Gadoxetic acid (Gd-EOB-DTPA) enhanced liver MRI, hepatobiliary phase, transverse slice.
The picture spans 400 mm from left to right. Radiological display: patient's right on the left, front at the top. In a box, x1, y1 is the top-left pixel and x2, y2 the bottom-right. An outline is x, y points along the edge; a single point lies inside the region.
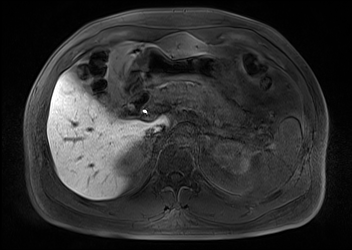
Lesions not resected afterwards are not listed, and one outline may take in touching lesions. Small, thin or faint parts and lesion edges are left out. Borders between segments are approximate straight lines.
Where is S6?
Outline 140,139 141,139 134,147 125,151 117,161 116,167 125,176 128,183 122,192 115,197 104,199 91,199 85,197 66,185 57,173 55,166 56,163.
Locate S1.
x1=152 y1=114 x2=170 y2=126.
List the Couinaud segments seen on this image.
S1, S5 and S6.
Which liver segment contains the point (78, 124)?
S5.